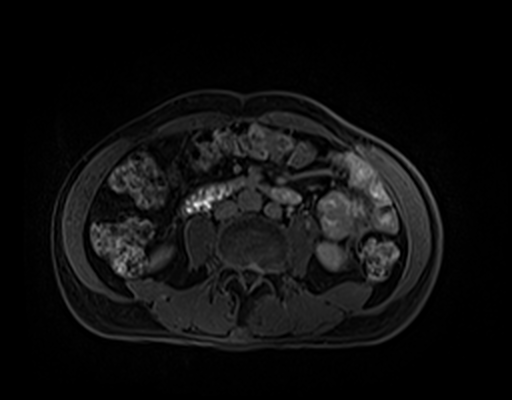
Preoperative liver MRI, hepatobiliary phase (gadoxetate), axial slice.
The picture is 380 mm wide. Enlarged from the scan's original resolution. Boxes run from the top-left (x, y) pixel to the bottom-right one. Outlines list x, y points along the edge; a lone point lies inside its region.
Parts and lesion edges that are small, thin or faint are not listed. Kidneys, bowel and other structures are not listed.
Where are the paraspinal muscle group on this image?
The right paraspinal muscle group occupies (152, 286) to (237, 333). The left paraspinal muscle group is seen at (252, 292) to (343, 335).